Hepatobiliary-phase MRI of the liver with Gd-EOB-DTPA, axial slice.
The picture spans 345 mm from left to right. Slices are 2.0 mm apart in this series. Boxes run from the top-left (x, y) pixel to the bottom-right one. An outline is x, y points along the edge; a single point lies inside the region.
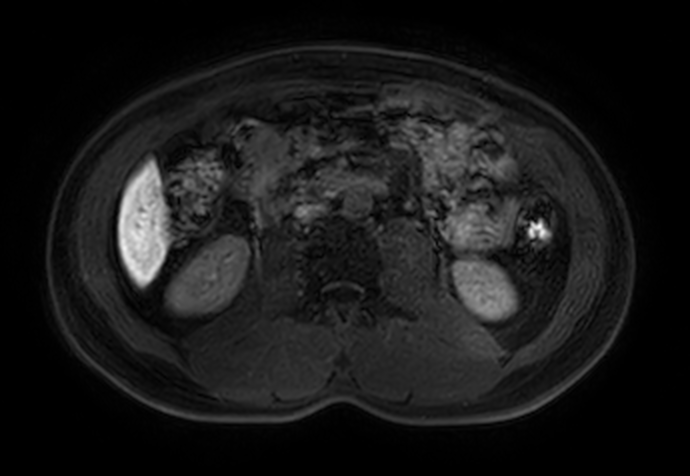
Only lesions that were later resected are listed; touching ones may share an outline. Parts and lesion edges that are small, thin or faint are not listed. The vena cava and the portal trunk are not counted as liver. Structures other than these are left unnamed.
Located structures:
- Liver: outline 148,164 155,166 159,176 165,253 153,277 147,283 138,283 122,255 120,212 128,186
- Right paraspinal muscle group (erector spinae): outline 280,318 293,318 312,330 327,332 335,359 327,379 317,389 297,397 280,397 270,391 261,401 234,399 212,389 192,367 190,358 198,348 239,342 262,330 271,330
- Left paraspinal muscle group (erector spinae): outline 414,328 427,330 450,350 495,358 499,369 493,381 465,397 430,401 412,399 411,391 405,399 388,399 352,375 350,344 356,338 383,340 390,330 407,338